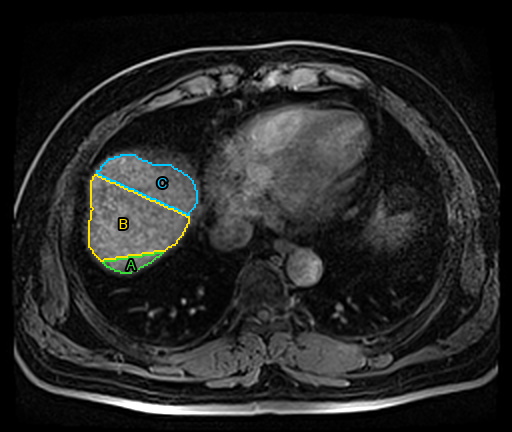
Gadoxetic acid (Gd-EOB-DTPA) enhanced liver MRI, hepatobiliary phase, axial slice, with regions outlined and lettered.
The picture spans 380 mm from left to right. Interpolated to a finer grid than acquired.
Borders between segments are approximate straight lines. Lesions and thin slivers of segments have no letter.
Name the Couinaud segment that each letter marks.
A: segment VII
B: segment VIII
C: segment IV